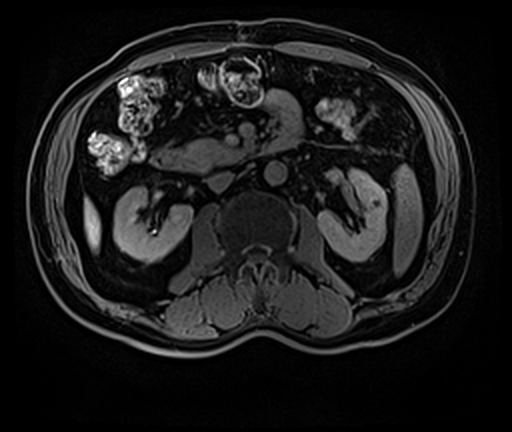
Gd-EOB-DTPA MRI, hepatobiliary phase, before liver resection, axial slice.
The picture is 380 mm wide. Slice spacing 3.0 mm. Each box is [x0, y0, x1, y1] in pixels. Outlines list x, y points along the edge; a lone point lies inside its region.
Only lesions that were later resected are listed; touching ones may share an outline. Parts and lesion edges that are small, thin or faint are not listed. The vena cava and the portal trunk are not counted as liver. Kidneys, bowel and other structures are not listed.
Liver: [84, 200, 99, 247]. The spleen lies at [394, 166, 421, 271]. The right paraspinal musculature lies at [162, 276, 255, 335]. The left paraspinal musculature lies at [264, 272, 351, 335].
No lesion that was later resected is cut by this slice.